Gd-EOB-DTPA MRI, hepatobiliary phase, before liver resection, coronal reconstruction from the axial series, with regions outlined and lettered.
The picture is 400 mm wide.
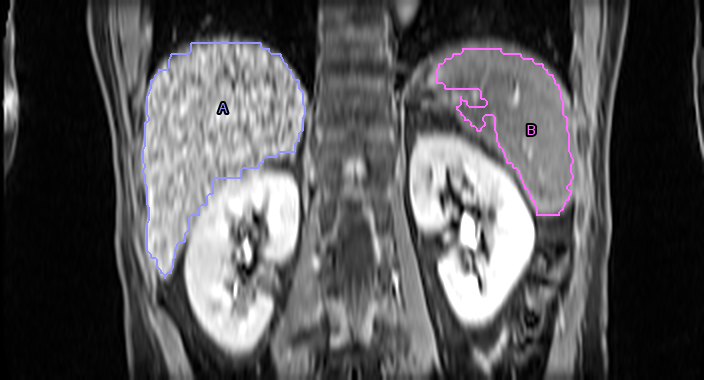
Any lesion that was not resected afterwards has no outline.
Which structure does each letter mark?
A: liver
B: spleen